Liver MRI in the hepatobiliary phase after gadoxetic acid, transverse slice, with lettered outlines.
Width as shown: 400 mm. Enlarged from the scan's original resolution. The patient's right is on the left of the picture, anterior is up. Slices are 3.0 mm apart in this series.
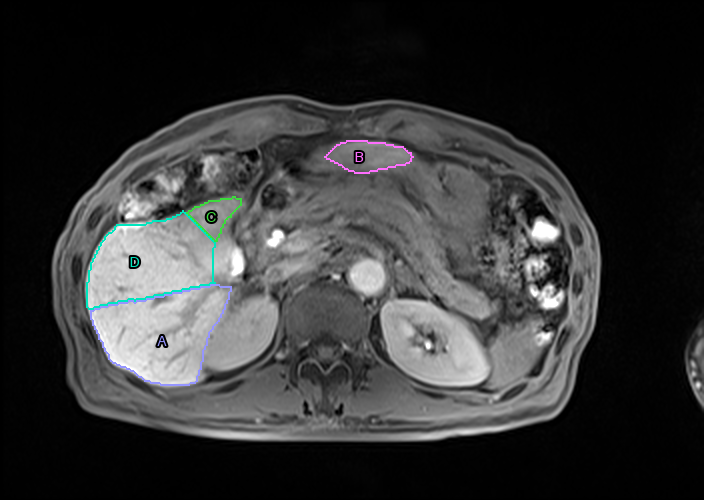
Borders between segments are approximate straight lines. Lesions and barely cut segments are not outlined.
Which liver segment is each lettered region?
A: segment VI
B: segment III
C: segment IV
D: segment V